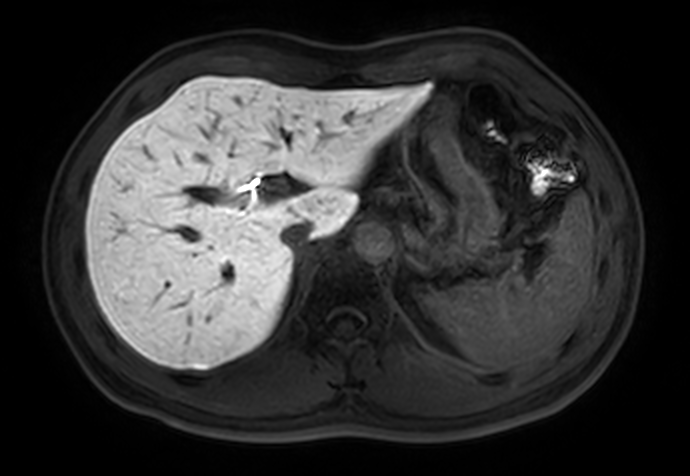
Preoperative liver MRI, hepatobiliary phase (gadoxetate), axial image.
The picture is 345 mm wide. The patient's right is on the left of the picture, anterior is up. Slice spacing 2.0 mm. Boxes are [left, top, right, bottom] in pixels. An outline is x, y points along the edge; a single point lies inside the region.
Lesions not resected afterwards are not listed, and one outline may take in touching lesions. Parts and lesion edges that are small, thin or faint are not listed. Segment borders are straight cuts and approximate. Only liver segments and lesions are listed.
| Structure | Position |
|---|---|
| S1 | (325, 209) |
| S3 | (333, 132) |
| S4 | (243, 118) |
| S5 | (140, 188) |
| S6 | (196, 303) |
No resected lesion lies on this slice.